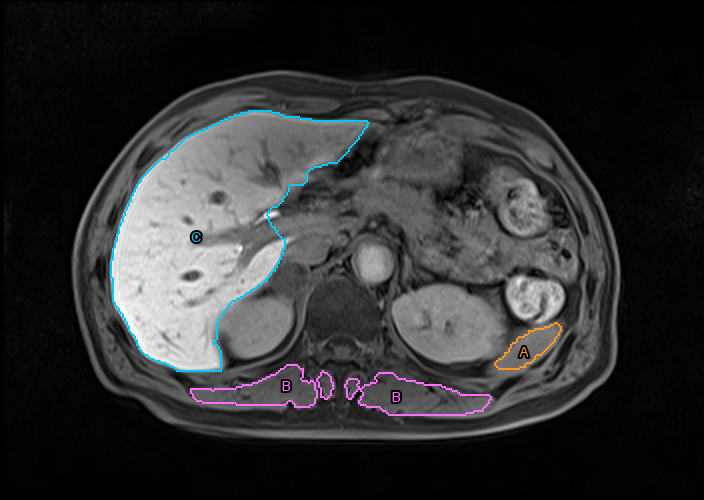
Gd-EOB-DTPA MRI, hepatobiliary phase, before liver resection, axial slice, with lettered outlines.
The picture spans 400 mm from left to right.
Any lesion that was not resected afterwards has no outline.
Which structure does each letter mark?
A: spleen
B: back muscle group (paraspinal)
C: liver